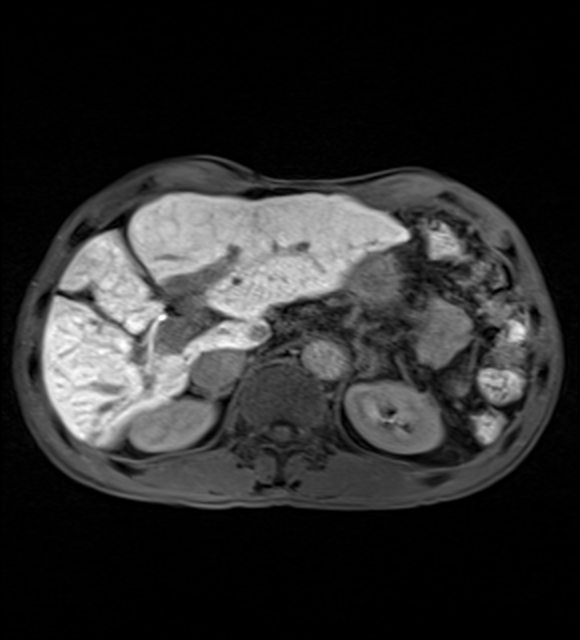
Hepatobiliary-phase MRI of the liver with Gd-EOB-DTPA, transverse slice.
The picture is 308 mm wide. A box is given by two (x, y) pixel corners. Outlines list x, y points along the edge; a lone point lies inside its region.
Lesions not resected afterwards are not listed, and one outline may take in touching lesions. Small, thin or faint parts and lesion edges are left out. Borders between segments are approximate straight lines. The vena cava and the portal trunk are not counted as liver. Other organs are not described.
The liver is seen at outline (170, 194) (343, 196) (407, 237) (364, 251) (327, 291) (268, 305) (257, 318) (271, 328) (263, 343) (200, 353) (177, 393) (96, 445) (60, 417) (42, 363) (54, 298) (102, 311) (91, 287) (60, 285) (84, 244) (117, 234) (159, 304) (129, 334) (140, 346) (181, 354) (230, 317) (162, 285) (134, 251) (134, 214). The right back muscle group (paraspinal) lies at (222, 475). Left back muscle group (paraspinal): (347, 475). The lesion occupies (244, 322)-(271, 341), in S1, longest diameter 15 mm here, darker than the surrounding parenchyma.